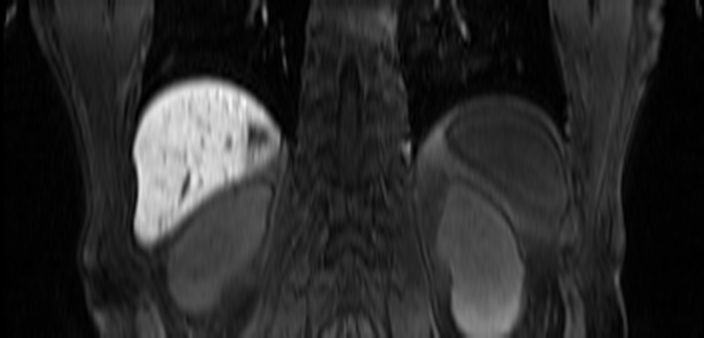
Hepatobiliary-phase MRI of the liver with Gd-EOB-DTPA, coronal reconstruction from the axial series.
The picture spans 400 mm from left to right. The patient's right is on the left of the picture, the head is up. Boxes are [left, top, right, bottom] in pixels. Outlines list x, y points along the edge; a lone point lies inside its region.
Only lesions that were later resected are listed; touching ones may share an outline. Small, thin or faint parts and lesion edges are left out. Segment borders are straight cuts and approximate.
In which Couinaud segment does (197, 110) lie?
Segment VII.
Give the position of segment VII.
[136, 79, 279, 142].
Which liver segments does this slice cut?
Segments VI and VII.